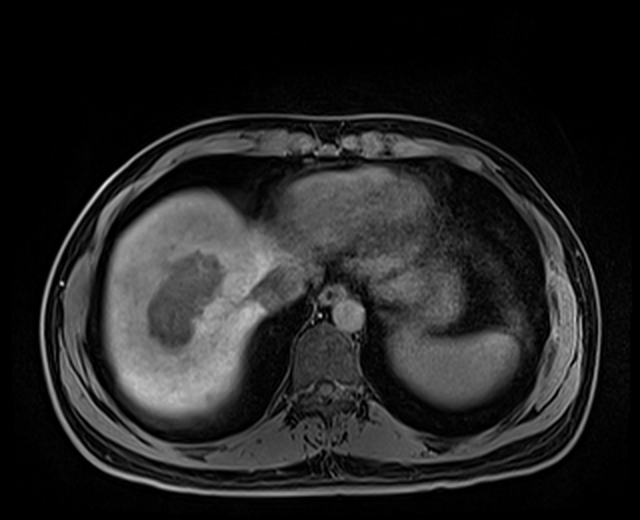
Gd-EOB-DTPA MRI, hepatobiliary phase, before liver resection, axial image.
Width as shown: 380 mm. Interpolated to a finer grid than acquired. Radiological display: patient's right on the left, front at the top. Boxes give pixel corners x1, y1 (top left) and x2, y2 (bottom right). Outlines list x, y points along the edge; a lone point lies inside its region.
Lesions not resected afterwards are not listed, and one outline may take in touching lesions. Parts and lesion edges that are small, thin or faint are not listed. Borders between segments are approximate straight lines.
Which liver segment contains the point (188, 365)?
Segment VII.
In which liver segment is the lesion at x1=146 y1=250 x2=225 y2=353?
Segment VIII, partly also segment VII.
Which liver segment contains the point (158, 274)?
Segment VIII.
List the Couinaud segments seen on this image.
Segments IV, VII and VIII.
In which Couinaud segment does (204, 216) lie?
Segment IV.
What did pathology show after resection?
Hepatocellular carcinoma.